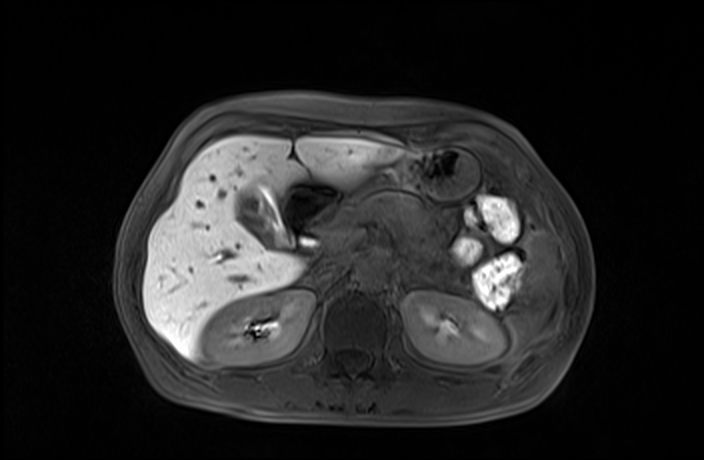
Hepatobiliary-phase MRI of the liver with Gd-EOB-DTPA, axial slice.
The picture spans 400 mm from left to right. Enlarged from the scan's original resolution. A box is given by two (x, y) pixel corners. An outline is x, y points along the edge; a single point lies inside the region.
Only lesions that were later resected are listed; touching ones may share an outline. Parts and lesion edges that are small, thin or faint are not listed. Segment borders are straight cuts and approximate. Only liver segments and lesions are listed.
Segment 3 lies at (336, 161). Segment 4: (246, 160). Segment 5 lies at (198, 236). Segment 6 is seen at (177, 307).
This slice passes through no resected lesion.